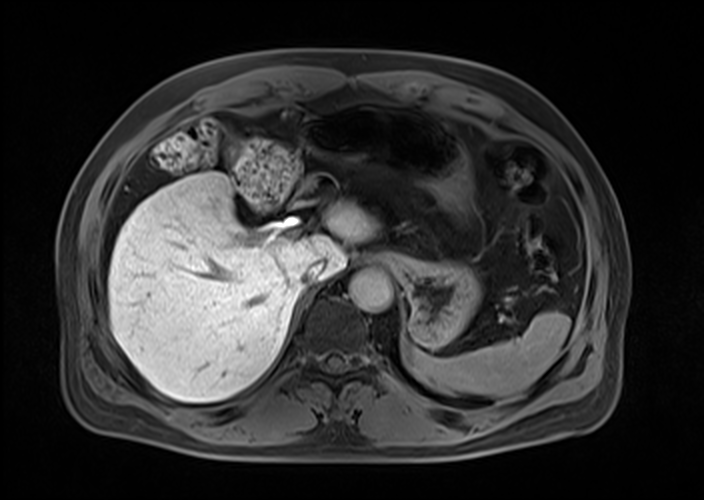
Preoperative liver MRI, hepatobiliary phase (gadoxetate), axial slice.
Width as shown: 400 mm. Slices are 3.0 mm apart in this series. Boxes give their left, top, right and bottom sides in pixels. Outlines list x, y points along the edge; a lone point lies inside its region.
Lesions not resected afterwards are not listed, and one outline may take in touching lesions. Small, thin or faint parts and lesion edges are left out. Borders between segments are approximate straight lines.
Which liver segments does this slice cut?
Segments I, III, V and VI.
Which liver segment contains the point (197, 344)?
Segment VI (right posterior section, inferior).
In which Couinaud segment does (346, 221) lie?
Segment III (left lateral section, inferior).
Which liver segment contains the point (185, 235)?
Segment V (right anterior section, inferior).
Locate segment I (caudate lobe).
Outline (314, 234) (323, 234) (339, 246) (347, 258) (345, 269) (340, 269) (339, 273) (331, 277) (318, 279) (320, 270) (324, 269) (321, 261) (310, 263) (305, 271) (294, 271) (288, 265) (286, 250) (302, 238) (311, 238).